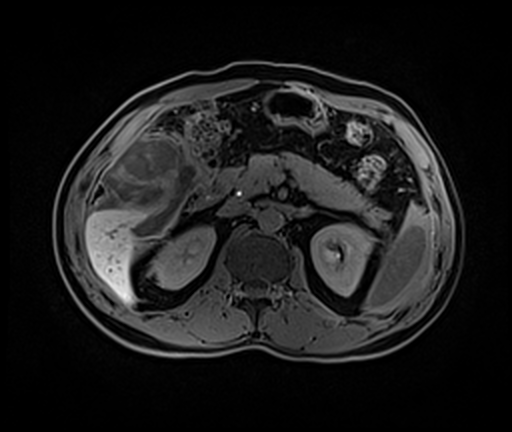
Gd-EOB-DTPA MRI, hepatobiliary phase, before liver resection, axial slice.
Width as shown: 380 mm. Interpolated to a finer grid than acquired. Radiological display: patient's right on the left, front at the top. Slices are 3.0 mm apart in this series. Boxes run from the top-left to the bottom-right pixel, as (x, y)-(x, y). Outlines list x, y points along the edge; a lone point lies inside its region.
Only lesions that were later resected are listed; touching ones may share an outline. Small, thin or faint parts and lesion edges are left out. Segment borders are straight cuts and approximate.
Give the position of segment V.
Outline (148, 136) (161, 136) (179, 142) (197, 170) (195, 183) (187, 190) (185, 201) (173, 225) (163, 233) (86, 233) (86, 208) (92, 200) (97, 200) (106, 193) (102, 191) (104, 184) (100, 178) (130, 146).
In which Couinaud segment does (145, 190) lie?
Segment V.
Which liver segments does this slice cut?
Segments V and VI.
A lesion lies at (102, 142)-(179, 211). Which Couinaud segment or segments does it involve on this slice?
Segment V.
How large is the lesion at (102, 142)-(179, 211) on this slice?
About 62 mm.
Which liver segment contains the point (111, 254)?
Segment VI.
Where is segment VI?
Outline (86, 234) (159, 234) (161, 236) (145, 251) (138, 253) (129, 264) (129, 285) (135, 294) (133, 303) (126, 303) (123, 299) (120, 299) (108, 285) (108, 282) (98, 275) (86, 249).
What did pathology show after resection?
Hepatocellular carcinoma.